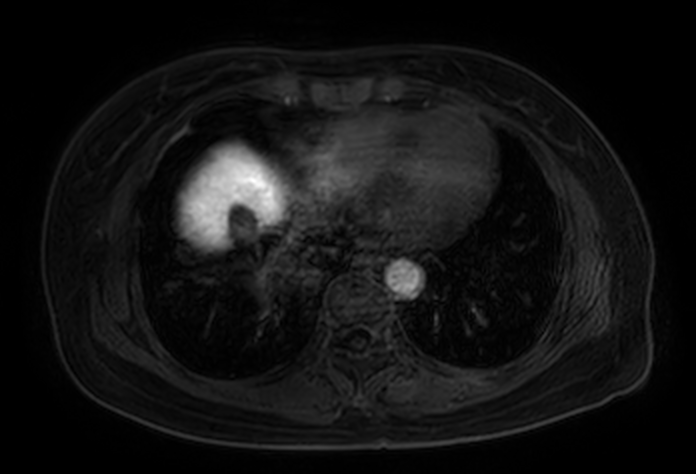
Preoperative liver MRI, hepatobiliary phase (gadoxetate), transverse slice.
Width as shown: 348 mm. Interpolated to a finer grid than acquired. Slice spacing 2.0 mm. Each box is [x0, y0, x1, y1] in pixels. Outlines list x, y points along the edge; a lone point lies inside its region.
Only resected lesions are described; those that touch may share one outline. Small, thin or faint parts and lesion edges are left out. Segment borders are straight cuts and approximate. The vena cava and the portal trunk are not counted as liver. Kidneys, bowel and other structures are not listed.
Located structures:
- Liver: outline 228,148 251,154 275,180 281,194 279,211 269,221 260,223 257,235 245,243 231,239 208,243 184,225 182,198 216,154
- Liver lesion: outline 236,202 243,202 253,208 259,220 257,235 245,243 236,243 230,237 228,210; located in segment VIII, partly also segment IV; 21 mm across on this slice; hypointense relative to the liver